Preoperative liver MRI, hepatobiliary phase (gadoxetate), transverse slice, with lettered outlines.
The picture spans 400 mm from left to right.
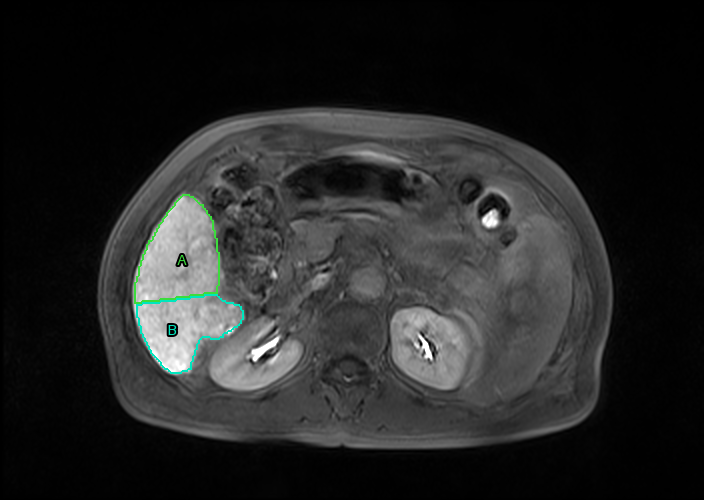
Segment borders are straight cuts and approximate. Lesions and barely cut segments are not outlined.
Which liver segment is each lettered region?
A: Couinaud segment V
B: Couinaud segment VI